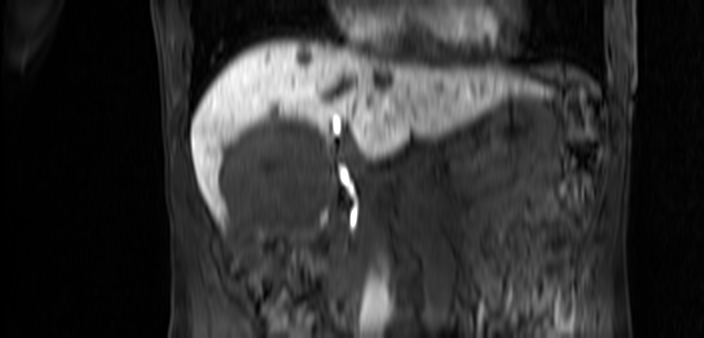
Gd-EOB-DTPA MRI, hepatobiliary phase, before liver resection, coronal reformatted image.
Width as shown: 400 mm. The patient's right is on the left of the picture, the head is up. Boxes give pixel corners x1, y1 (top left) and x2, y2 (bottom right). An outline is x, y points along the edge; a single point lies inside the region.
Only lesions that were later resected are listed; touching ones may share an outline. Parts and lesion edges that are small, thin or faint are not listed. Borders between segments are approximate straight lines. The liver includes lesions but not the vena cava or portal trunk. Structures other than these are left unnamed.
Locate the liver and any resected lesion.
The liver occupies outline 275,37 330,42 379,69 395,63 506,69 543,85 549,98 503,94 438,136 409,131 393,157 362,157 348,117 331,115 335,215 320,216 312,237 261,237 249,252 234,252 224,246 198,178 194,117 229,63. Liver lesion: x1=216 y1=111 x2=337 y2=247, in S5, longest diameter 88 mm here, darker than the surrounding parenchyma.